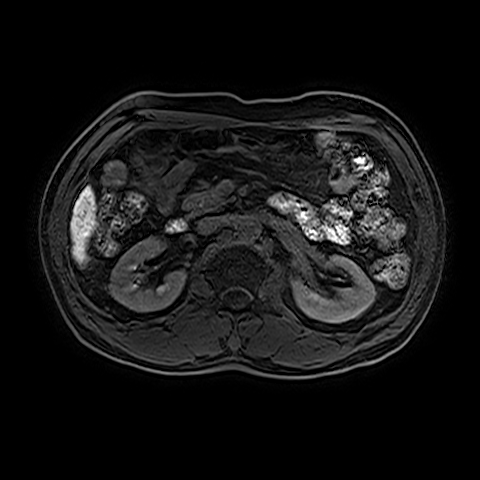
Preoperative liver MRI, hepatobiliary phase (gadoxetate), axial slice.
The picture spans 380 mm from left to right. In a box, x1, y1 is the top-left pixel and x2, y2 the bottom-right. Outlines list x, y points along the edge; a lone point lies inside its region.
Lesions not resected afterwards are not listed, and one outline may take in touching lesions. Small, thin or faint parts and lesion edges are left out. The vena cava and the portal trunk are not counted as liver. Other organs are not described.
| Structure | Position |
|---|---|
| liver | x1=71 y1=188 x2=94 y2=263 |
| right back muscle group (paraspinal) | x1=131 y1=306 x2=231 y2=358 |
| left back muscle group (paraspinal) | x1=239 y1=315 x2=345 y2=365 |